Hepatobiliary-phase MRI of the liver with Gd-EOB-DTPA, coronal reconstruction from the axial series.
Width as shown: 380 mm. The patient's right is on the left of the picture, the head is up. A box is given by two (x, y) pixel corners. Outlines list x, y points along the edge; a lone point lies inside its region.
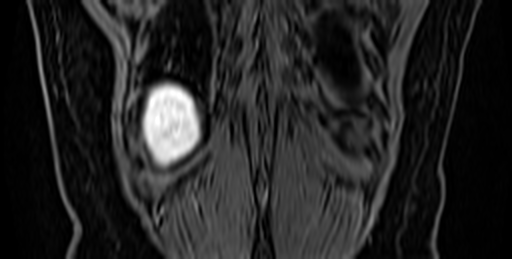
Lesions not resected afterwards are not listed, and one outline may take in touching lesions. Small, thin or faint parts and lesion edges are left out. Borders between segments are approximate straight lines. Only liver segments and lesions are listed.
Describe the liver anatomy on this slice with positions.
Segment VI: (170, 125).
No lesion that was later resected is cut by this slice.